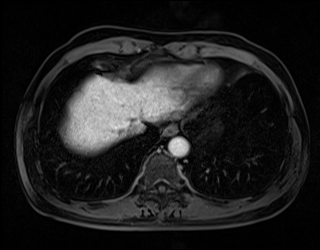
Gadoxetic acid (Gd-EOB-DTPA) enhanced liver MRI, hepatobiliary phase: 6 axial slices through the liver, ordered from head to feet.
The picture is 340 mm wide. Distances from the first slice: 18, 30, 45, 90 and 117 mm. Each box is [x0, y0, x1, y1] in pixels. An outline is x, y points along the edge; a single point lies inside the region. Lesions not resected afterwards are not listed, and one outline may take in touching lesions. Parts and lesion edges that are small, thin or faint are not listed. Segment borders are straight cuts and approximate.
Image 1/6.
Cuts Couinaud segments II, IV, VII and VIII.
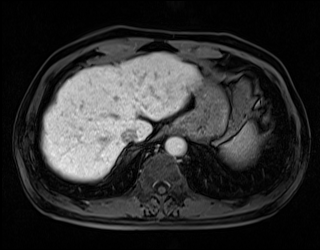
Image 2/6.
Cuts Couinaud segments I, II, IV, VII and VIII.
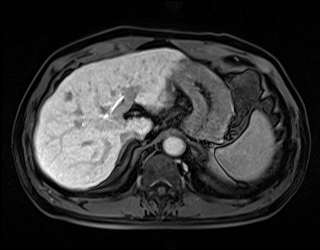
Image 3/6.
Cuts Couinaud segments I, II, IV, VII and VIII. Focal liver lesion at [64, 91, 73, 102], lying in Couinaud segment VIII, 14 mm across on this slice, hypointense to the surrounding liver.
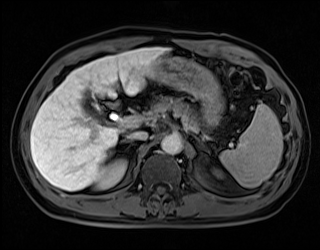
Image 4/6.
Cuts Couinaud segments III, IV, V and VI.
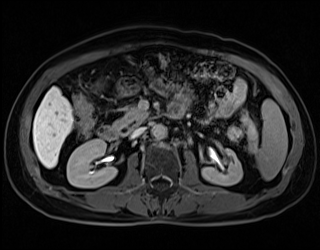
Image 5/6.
Cuts the liver.
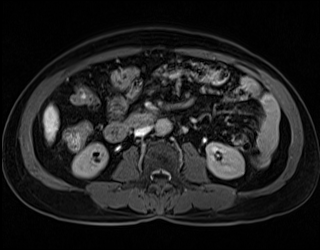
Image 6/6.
Cuts the liver.
Summary: focal liver lesion in Couinaud segment VIII, up to 14 mm across; later resected. Pathology result on record: hepatocellular carcinoma. Pathology of the surrounding liver: fibrosis or cirrhosis.